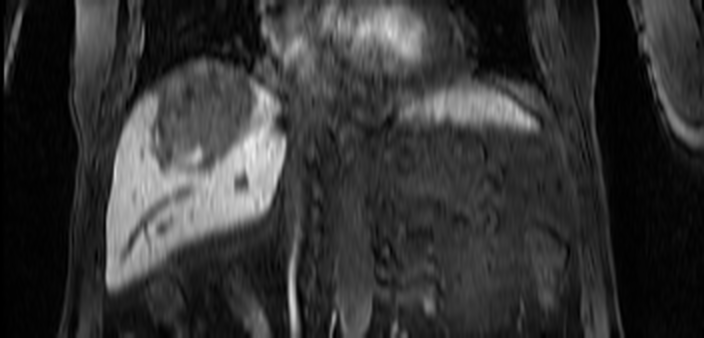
Liver MRI in the hepatobiliary phase after gadoxetic acid, coronal reformat.
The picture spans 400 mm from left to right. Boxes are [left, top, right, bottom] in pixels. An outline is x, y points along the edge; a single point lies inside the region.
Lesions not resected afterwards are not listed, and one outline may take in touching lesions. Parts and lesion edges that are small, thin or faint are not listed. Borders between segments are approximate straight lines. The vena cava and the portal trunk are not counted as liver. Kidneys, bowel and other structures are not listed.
Liver: outline 181,63 226,63 237,74 256,79 277,101 287,128 277,188 269,209 252,226 215,231 212,237 181,247 164,263 155,263 144,274 129,279 123,289 106,289 106,212 118,143 138,101 and outline 442,85 489,85 491,90 508,95 523,111 528,111 539,135 523,136 520,131 505,131 502,126 461,126 458,120 402,120 406,107 413,100 432,95. The liver lesion occupies outline 181,63 224,63 235,74 248,74 257,96 249,120 239,128 235,146 219,157 208,173 195,173 192,168 171,168 162,162 158,143 154,141 152,122 158,109 154,91 166,88, located in segment VIII, 70 mm across on this slice, hypointense to the surrounding liver.